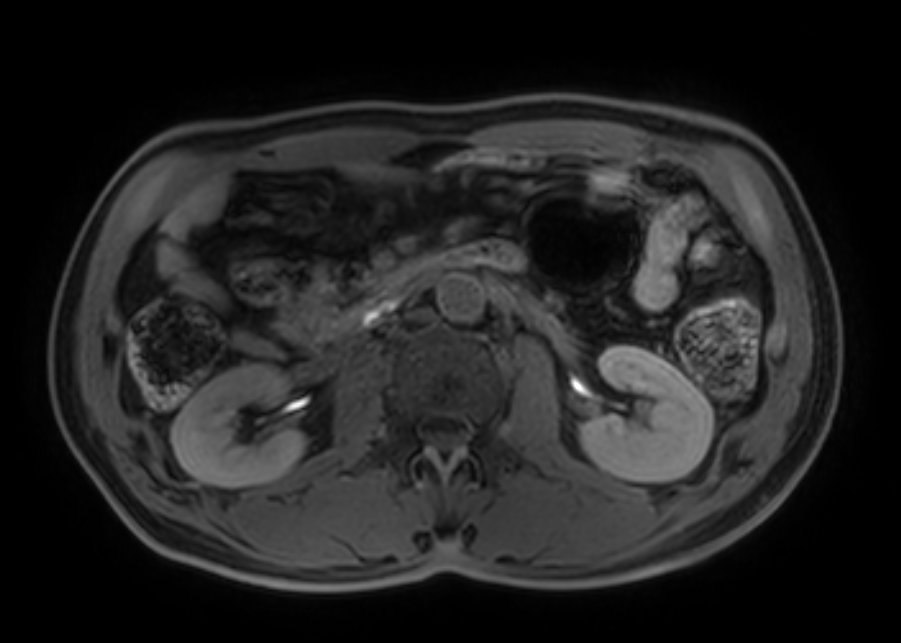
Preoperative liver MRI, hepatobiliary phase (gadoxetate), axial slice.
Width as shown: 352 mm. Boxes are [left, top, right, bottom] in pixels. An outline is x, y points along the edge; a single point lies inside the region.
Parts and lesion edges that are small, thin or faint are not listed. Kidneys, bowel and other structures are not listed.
The right paraspinal musculature lies at [235, 471, 435, 563]. Left paraspinal musculature: (529, 517).